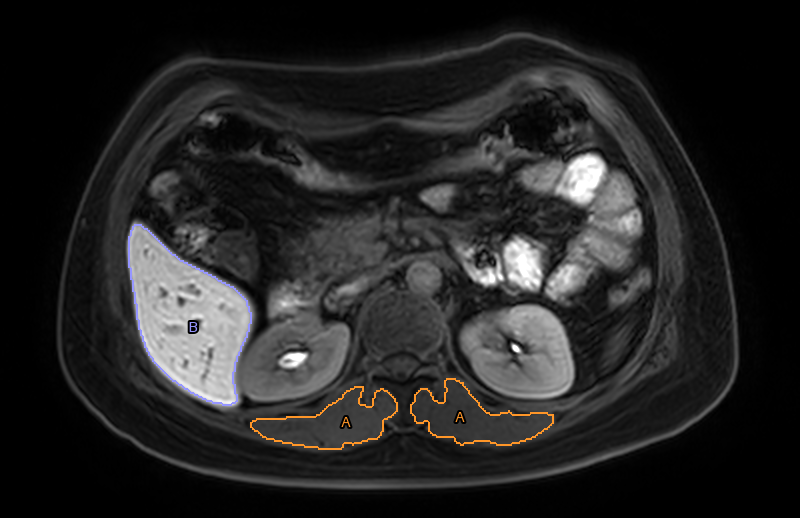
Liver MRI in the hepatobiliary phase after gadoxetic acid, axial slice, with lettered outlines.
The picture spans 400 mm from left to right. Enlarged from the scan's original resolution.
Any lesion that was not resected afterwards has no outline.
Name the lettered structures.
A: back muscle group (paraspinal)
B: liver